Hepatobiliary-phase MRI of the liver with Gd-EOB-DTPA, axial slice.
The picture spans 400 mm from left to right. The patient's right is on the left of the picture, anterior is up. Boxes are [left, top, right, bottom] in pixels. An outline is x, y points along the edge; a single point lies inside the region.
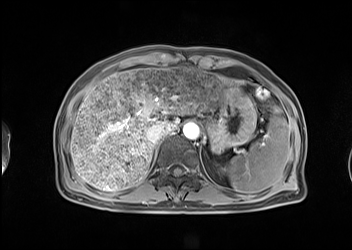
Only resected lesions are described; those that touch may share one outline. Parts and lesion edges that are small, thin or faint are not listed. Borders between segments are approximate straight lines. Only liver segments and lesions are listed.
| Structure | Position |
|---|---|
| S1 | outline 154,115 166,116 167,119 170,121 172,121 176,117 180,118 177,128 173,131 166,131 161,125 151,125 148,127 146,126 148,121 150,120 |
| S2 | [153, 69, 231, 116] |
| S4 | outline 150,69 152,69 157,111 160,113 154,114 147,121 145,126 129,120 115,113 114,111 85,98 99,82 109,76 123,71 |
| S7 | outline 144,142 149,142 153,146 147,173 136,184 128,188 118,190 104,190 97,188 82,178 75,169 76,165 90,161 91,159 |
| S8 | outline 83,99 91,101 129,121 144,127 147,140 91,158 90,160 75,165 71,156 71,140 73,128 76,124 78,108 |
This slice passes through no resected lesion.